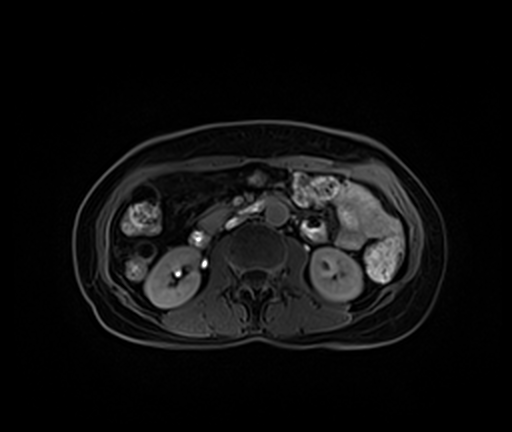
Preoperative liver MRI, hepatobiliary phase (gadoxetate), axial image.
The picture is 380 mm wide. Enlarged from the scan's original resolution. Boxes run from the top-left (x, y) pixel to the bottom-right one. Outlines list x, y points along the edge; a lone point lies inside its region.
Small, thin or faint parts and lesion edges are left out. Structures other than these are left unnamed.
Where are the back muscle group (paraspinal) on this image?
The right back muscle group (paraspinal) lies at (162, 298) to (245, 335). The left back muscle group (paraspinal) is seen at (264, 298) to (351, 335).